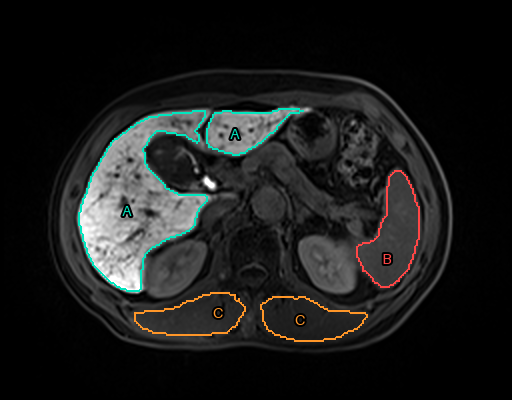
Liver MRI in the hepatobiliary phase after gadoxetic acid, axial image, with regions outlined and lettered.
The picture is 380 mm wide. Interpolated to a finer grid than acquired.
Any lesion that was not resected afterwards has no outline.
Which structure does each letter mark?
A: liver
B: spleen
C: paraspinal musculature